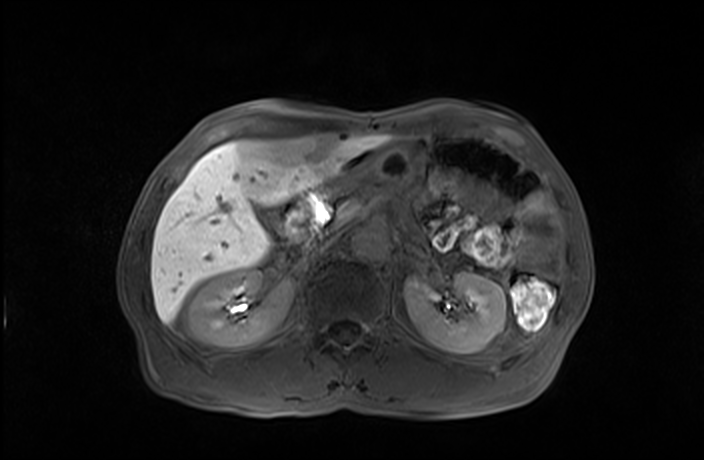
Hepatobiliary-phase MRI of the liver with Gd-EOB-DTPA, axial slice.
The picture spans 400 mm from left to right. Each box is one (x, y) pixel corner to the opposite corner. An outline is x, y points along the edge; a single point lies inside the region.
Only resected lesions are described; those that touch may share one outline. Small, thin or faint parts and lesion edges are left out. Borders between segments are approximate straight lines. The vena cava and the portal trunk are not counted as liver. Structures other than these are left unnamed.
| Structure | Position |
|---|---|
| liver | outline 376,134 387,134 391,141 346,161 341,173 327,183 306,189 281,205 262,205 256,201 253,215 269,236 269,251 257,265 238,267 198,281 183,296 175,319 171,323 162,323 150,285 154,230 172,192 204,154 236,140 257,140 266,144 339,144 342,140 |
| right paraspinal musculature | outline 290,342 308,366 316,356 325,356 335,364 337,375 325,384 327,391 321,397 294,395 287,401 246,401 210,377 210,364 235,360 245,366 256,356 265,358 274,348 |
| left paraspinal musculature | outline 402,348 414,360 438,370 461,366 487,370 493,375 489,385 481,391 441,403 408,403 391,397 370,399 362,382 352,377 352,364 369,358 379,366 386,354 |
No lesion that was later resected is cut by this slice.